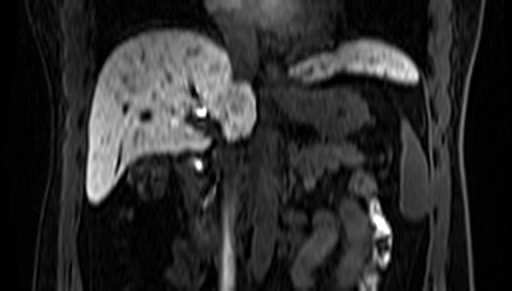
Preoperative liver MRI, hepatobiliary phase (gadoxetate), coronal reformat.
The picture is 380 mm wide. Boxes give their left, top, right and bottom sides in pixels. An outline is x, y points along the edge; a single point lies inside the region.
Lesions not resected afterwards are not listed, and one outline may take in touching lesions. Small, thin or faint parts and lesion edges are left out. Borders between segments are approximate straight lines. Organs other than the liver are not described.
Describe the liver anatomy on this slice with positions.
Segment I lies at left=218, top=82, right=255, bottom=136. Segment II lies at outline (353, 40) (376, 40) (403, 53) (417, 73) (413, 83) (371, 68) (366, 72) (340, 68) (318, 80) (292, 75) (294, 65) (322, 53) (336, 53). Segment V: left=86, top=105, right=207, bottom=201. Segment VIII occupies left=94, top=28, right=231, bottom=104.